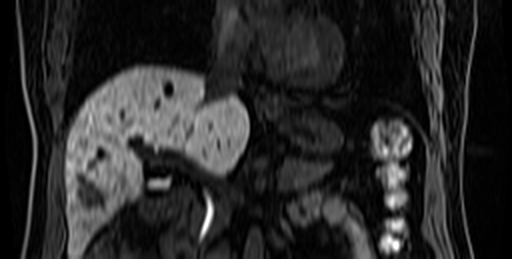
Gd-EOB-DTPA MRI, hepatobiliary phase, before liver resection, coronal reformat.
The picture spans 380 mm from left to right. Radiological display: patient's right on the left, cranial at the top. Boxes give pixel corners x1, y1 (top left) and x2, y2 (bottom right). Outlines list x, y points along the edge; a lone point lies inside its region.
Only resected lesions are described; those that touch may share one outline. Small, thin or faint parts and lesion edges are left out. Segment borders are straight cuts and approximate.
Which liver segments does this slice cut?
S1, S4, S5 and S8.
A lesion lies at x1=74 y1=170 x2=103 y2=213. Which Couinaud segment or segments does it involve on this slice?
S5.
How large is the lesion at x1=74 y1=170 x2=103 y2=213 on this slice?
About 34 mm.
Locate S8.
Outline 134,65 171,65 173,69 185,69 201,78 203,91 197,106 201,132 195,148 134,145 132,149 68,149 70,130 84,102 107,81.
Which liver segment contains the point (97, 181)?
S5.